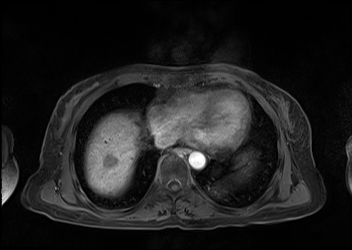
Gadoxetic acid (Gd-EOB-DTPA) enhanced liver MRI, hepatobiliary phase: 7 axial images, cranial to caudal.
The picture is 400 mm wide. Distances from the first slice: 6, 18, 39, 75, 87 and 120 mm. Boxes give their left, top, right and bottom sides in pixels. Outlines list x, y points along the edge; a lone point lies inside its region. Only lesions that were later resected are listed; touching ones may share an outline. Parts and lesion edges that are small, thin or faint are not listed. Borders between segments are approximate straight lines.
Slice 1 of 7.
Cuts S4, S7 and S8. Lesion at left=103, top=154, right=117, bottom=166, located in S7, longest diameter 18 mm here, hypointense to the surrounding liver.
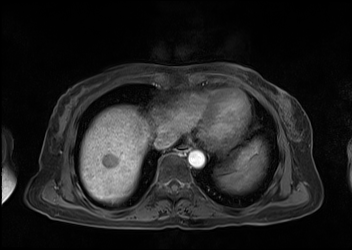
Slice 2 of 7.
Cuts S4, S7 and S8. Lesion at left=102, top=154, right=119, bottom=167, located in S7, longest diameter 20 mm here, hypointense to the surrounding liver.
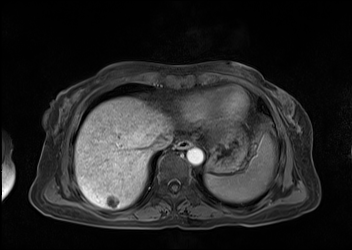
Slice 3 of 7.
Cuts S4, S7 and S8.
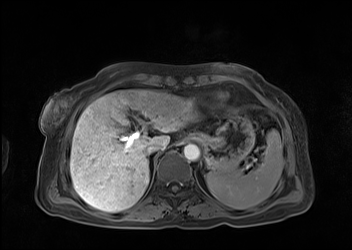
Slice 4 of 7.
Cuts S1, S2, S4, S7 and S8.
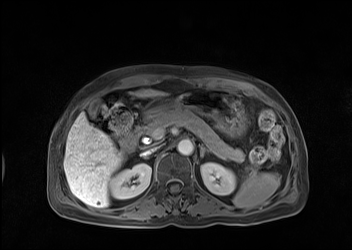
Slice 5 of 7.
Cuts S3, S5 and S6.
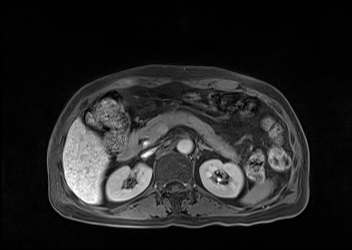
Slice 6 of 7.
Cuts S5 and S6.
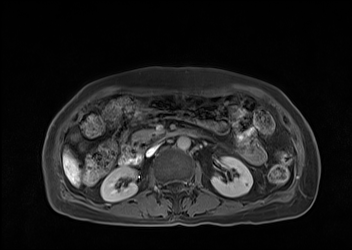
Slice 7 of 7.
Cuts the liver.
Summary: lesion in S7, up to 20 mm across; later resected. Histology of the resected specimen: hepatocellular carcinoma. Pathology of the surrounding liver: fibrosis or cirrhosis.